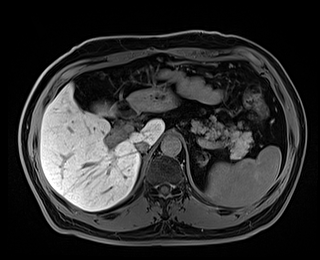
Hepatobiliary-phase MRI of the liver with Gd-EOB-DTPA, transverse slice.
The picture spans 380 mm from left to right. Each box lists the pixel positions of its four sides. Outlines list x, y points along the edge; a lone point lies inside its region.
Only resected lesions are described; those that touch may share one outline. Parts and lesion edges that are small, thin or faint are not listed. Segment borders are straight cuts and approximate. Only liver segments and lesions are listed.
Segment I (caudate lobe) occupies outline (153, 119) (160, 119) (164, 124) (163, 131) (155, 142) (151, 145) (144, 141) (133, 142) (130, 139) (132, 134) (139, 132) (149, 121). Segment IV (left medial section) occupies outline (68, 84) (70, 84) (72, 87) (72, 98) (74, 101) (60, 93) (60, 92) and outline (98, 108) (106, 108) (113, 113) (113, 115) (112, 116) (101, 116) (97, 112). Segment V (right anterior section, inferior) is seen at outline (59, 93) (73, 101) (81, 111) (98, 115) (109, 124) (109, 130) (104, 136) (103, 142) (110, 151) (112, 151) (118, 144) (129, 139) (133, 143) (135, 150) (45, 174) (40, 155) (42, 120) (47, 107). Segment VI (right posterior section, inferior) occupies outline (133, 151) (136, 151) (139, 156) (139, 164) (132, 187) (123, 198) (113, 205) (103, 209) (91, 211) (72, 203) (52, 186) (45, 175).